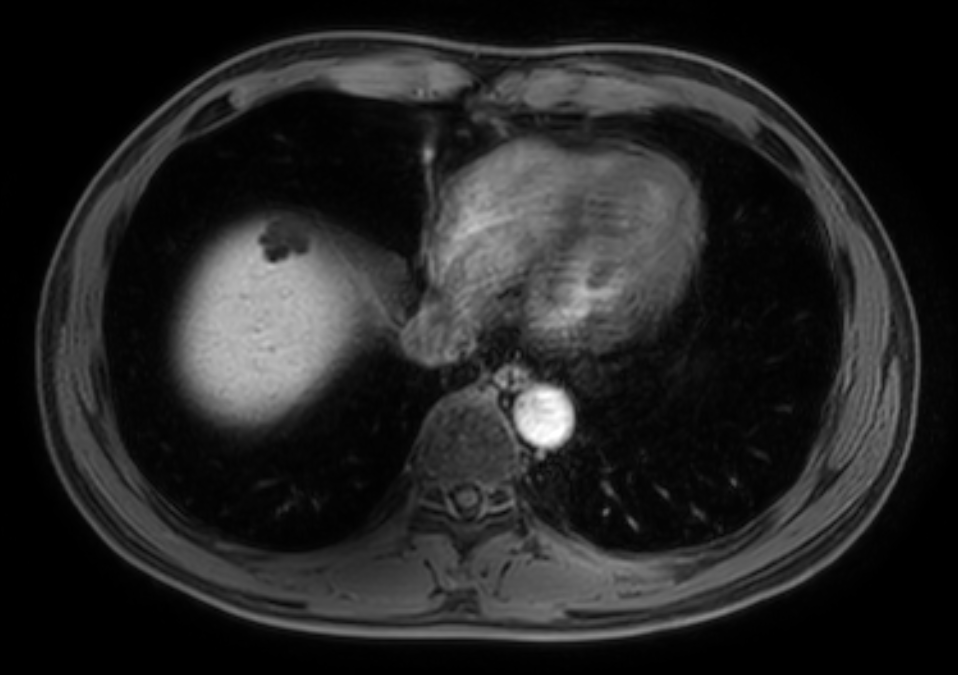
Preoperative liver MRI, hepatobiliary phase (gadoxetate), transverse slice.
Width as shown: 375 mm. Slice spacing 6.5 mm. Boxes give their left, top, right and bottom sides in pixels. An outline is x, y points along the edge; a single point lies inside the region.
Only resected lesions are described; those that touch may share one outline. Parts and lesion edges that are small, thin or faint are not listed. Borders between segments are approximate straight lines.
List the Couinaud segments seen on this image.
Segments IV, VII and VIII.
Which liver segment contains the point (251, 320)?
Segment VIII.